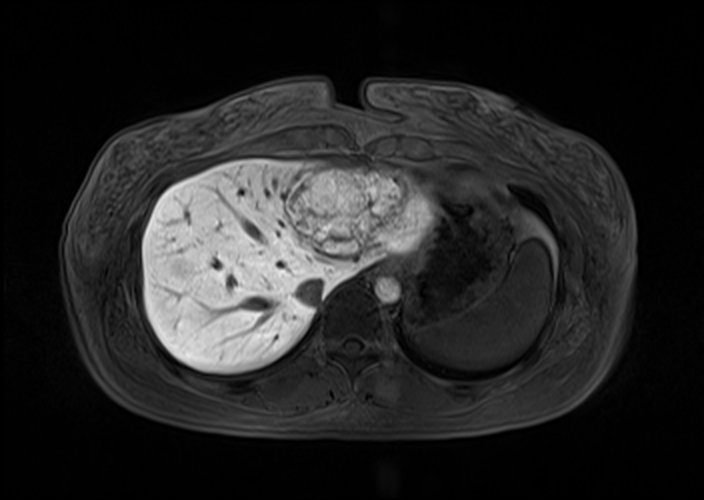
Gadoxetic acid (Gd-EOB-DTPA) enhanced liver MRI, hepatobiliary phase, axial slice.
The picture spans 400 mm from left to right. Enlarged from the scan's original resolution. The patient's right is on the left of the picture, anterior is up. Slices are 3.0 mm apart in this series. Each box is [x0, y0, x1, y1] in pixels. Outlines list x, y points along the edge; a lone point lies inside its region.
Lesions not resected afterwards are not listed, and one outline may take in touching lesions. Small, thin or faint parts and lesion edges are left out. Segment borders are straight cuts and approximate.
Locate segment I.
Outline 318,256 333,258 357,268 355,275 342,281 323,299 324,282 321,279 308,279 308,272 306,271 306,264.
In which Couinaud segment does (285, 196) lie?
Segment IV.
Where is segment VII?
Outline 284,294 295,294 302,304 315,308 315,315 287,353 263,367 241,373 208,373 190,367 168,351 148,321 148,314.
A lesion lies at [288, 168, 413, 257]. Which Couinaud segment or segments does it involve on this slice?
Segment II with extension into segment IV.
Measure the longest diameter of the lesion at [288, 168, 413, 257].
About 72 mm.
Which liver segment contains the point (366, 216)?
Segment II.
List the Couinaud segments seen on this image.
Segments I, II, IV, VII and VIII.
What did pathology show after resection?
Focal nodular hyperplasia.